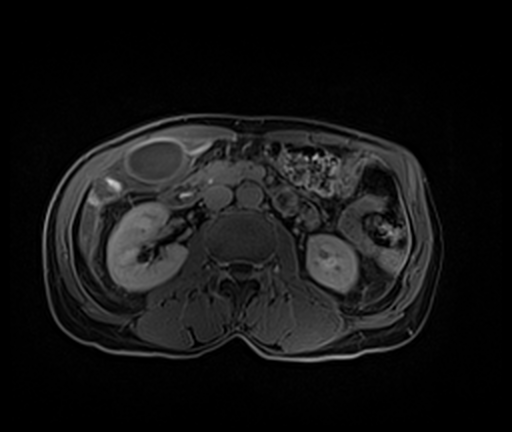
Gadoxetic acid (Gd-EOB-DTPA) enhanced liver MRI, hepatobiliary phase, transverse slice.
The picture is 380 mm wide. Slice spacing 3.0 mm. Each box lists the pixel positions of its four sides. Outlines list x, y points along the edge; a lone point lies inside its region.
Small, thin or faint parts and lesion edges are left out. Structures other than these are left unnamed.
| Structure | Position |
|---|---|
| right back muscle group (paraspinal) | outline (196, 292) (205, 294) (208, 306) (218, 294) (229, 300) (229, 321) (217, 335) (198, 341) (194, 328) (186, 325) (193, 343) (166, 347) (136, 333) (144, 314) (177, 302) (178, 296) (189, 300) |
| left back muscle group (paraspinal) | outline (256, 296) (269, 296) (268, 306) (276, 298) (289, 302) (301, 296) (310, 304) (317, 304) (341, 318) (343, 327) (321, 347) (286, 353) (279, 339) (271, 343) (260, 341) (246, 321) (246, 310) |